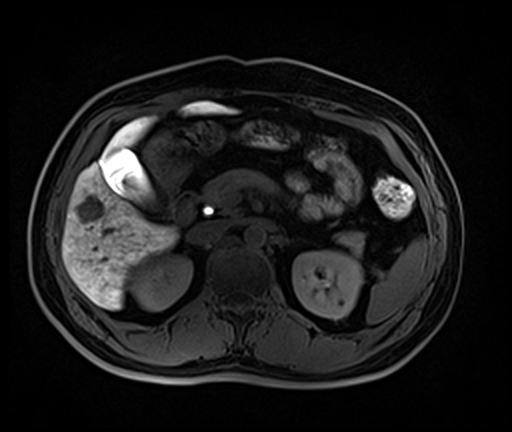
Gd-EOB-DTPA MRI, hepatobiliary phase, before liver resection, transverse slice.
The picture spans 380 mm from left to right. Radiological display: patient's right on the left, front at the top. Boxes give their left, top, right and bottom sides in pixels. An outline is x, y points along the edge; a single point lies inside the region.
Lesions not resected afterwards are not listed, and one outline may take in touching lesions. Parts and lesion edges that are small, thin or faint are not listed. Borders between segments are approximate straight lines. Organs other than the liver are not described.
{"S3": "left=184, top=102, right=233, bottom=113", "S4": "left=110, top=122, right=143, bottom=145", "S5": "outline (94, 164) (110, 194) (131, 206) (148, 224) (169, 228) (173, 232) (173, 239) (169, 243) (62, 247) (68, 206) (76, 180) (86, 168)", "S6": "outline (170, 242) (167, 247) (144, 255) (127, 268) (121, 284) (121, 299) (117, 309) (106, 309) (94, 303) (68, 273) (62, 255) (62, 248)", "lesion": "left=74, top=194, right=103, bottom=223; in S5; longest diameter 24 mm here; hypointense to the surrounding liver"}